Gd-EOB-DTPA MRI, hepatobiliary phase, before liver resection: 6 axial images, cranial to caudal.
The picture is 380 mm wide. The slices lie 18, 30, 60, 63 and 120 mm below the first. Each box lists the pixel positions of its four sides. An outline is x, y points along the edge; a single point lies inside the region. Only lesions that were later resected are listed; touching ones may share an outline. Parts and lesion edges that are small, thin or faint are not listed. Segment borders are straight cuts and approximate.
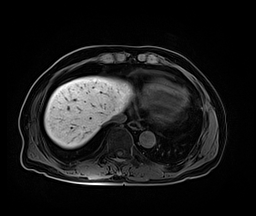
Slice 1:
Seen here: segments II, IV, VII and VIII.
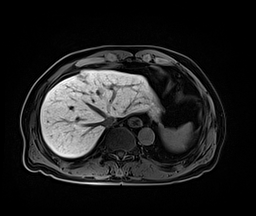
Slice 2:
Seen here: segments II, IV, VII and VIII. Focal liver lesion at left=80, top=70, right=88, bottom=77, in segment IV, measuring 14 mm on this slice.
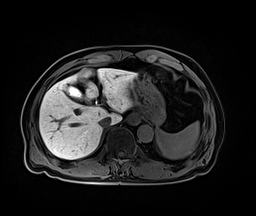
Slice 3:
Seen here: segments I, III, IV, VII and VIII. Focal liver lesion at left=78, top=68, right=93, bottom=77, located in segment IV, 25 mm across on this slice.
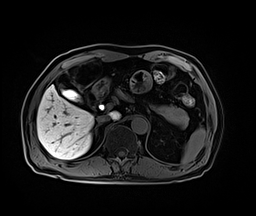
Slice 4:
Seen here: segments I, V and VI.
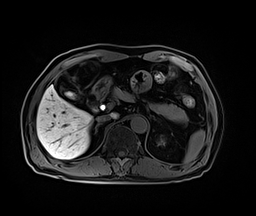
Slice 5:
Seen here: segments V and VI.
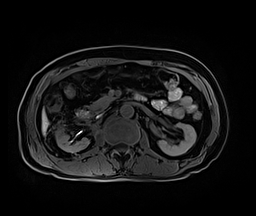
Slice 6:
Seen here: segment VI.
Overall: focal liver lesion in segment IV, up to 26 mm across; later resected.